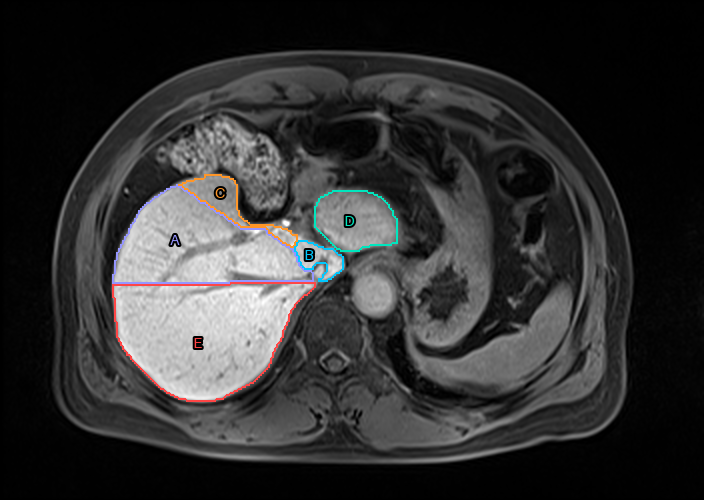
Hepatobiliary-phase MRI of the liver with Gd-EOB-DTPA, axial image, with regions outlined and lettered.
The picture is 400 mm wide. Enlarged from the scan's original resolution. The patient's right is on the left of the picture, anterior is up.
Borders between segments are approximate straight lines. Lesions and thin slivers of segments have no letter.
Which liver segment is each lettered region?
A: Couinaud segment V
B: Couinaud segment I
C: Couinaud segment IV
D: Couinaud segment III
E: Couinaud segment VI